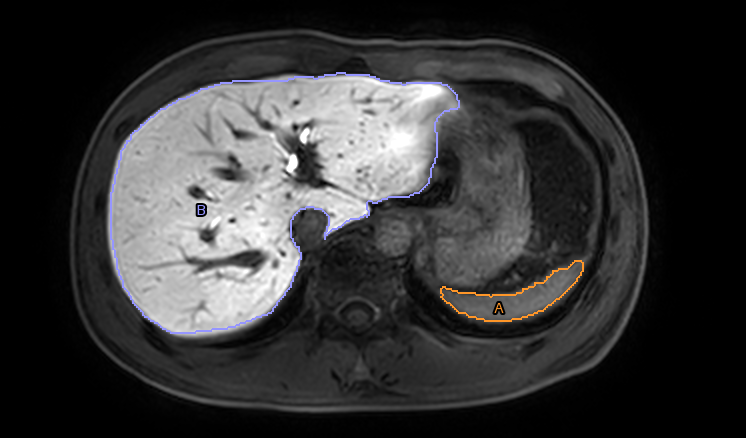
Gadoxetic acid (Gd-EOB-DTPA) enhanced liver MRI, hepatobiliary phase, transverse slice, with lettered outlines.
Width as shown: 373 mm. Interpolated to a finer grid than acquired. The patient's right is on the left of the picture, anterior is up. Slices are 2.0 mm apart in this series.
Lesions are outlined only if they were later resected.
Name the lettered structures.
A: spleen
B: liver